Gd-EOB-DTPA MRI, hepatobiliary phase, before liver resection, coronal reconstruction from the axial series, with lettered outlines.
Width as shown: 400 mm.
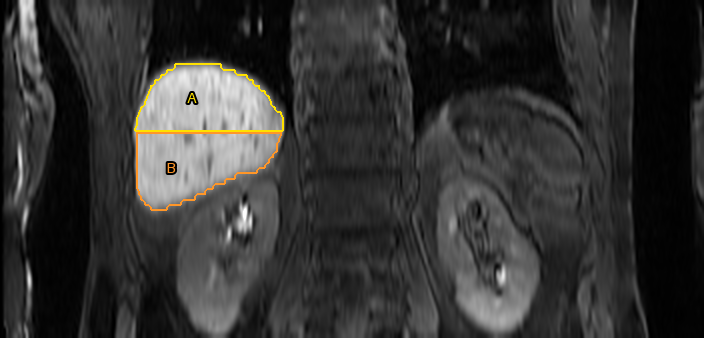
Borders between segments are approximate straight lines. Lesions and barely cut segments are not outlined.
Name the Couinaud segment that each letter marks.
A: S7
B: S6